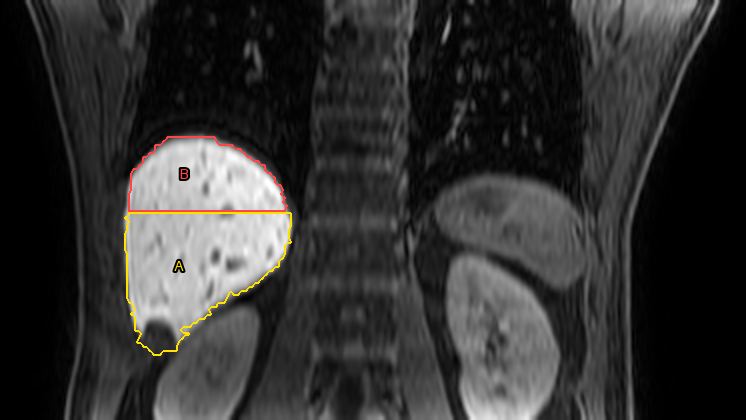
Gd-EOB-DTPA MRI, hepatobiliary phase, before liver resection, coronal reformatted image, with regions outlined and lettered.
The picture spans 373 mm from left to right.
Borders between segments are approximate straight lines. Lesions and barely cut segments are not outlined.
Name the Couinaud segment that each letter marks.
A: segment VI (right posterior section, inferior)
B: segment VII (right posterior section, superior)